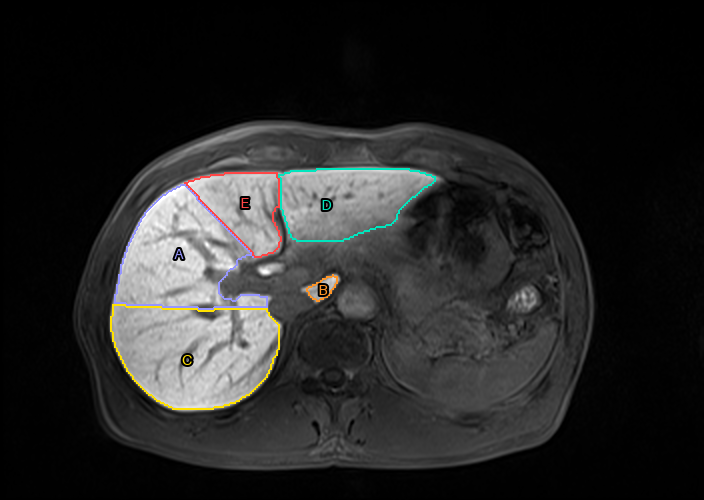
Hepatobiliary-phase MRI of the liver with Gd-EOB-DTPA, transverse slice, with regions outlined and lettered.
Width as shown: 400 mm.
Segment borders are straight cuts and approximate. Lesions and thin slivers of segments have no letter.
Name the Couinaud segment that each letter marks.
A: S8
B: S1
C: S7
D: S3
E: S4